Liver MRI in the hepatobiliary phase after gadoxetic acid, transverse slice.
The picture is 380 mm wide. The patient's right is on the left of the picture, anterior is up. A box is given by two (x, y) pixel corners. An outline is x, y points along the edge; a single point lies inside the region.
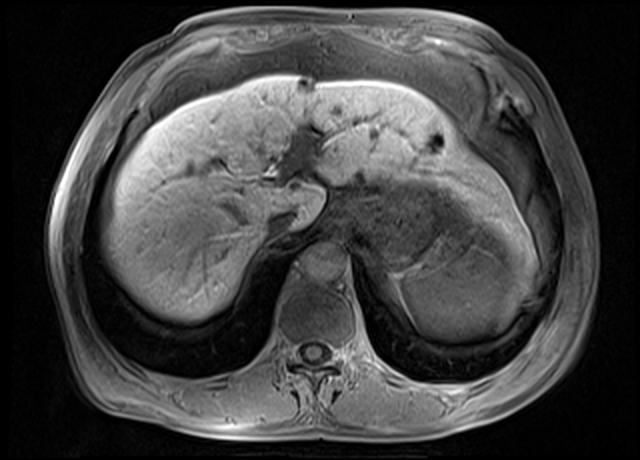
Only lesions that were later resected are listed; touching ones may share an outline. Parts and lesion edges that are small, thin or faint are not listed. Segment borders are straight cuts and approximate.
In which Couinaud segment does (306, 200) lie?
Segment I.
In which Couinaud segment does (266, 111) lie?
Segment IV.
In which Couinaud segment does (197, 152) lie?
Segment VIII.
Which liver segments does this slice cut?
Segments I, III, IV, VII and VIII.